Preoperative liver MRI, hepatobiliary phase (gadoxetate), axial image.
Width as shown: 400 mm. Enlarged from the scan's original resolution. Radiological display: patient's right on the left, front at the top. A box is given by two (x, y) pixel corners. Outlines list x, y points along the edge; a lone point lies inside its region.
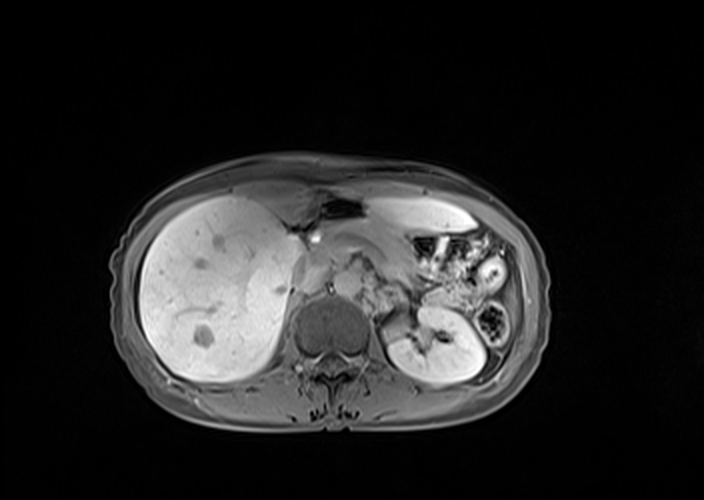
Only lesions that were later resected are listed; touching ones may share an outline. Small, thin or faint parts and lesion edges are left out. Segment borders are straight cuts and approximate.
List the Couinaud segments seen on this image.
Segments III, V and VI.
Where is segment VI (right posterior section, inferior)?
Outline (144, 262) (283, 306) (283, 325) (271, 359) (257, 373) (229, 383) (192, 381) (174, 373) (148, 343) (140, 323) (140, 276).
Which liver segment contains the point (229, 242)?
Segment V (right anterior section, inferior).
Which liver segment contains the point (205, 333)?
Segment VI (right posterior section, inferior).
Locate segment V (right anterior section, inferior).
Outline (226, 196) (259, 204) (290, 236) (301, 242) (303, 251) (291, 268) (291, 287) (285, 307) (146, 263) (152, 242) (172, 220) (188, 208).
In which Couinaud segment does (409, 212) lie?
Segment III (left lateral section, inferior).